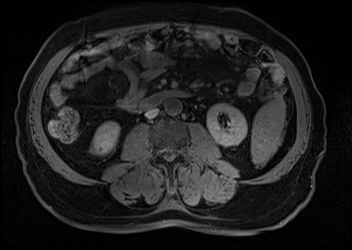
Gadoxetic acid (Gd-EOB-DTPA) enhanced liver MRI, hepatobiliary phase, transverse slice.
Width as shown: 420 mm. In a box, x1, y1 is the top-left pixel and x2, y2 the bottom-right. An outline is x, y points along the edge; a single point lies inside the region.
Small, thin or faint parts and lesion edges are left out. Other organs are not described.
Spleen: outline 275,100 281,100 284,104 284,119 282,123 281,137 276,143 273,151 266,161 255,163 253,161 252,154 253,139 251,138 253,135 253,126 256,122 258,112. Right paraspinal muscle group (erector spinae): outline 147,168 155,168 164,178 161,185 164,190 159,199 147,202 141,194 128,197 124,191 125,201 136,202 124,205 111,195 111,185 134,169. The left paraspinal muscle group (erector spinae) occupies outline 189,164 197,165 199,173 202,175 205,174 208,167 216,175 223,175 231,179 235,183 233,195 222,203 207,201 202,195 195,205 187,204 180,191 179,170 181,167 187,168.